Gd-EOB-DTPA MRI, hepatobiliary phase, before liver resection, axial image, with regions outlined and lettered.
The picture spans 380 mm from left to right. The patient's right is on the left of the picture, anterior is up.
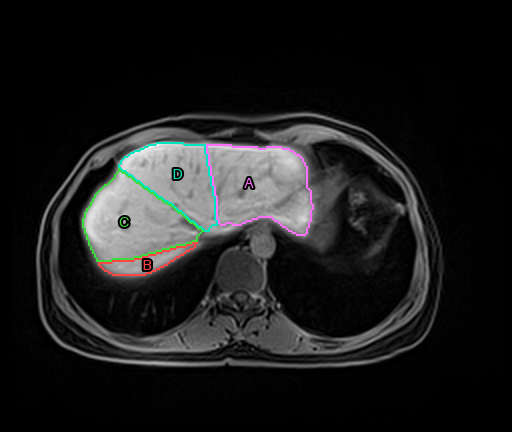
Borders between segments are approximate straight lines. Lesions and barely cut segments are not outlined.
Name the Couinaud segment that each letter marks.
A: S2
B: S7
C: S8
D: S4